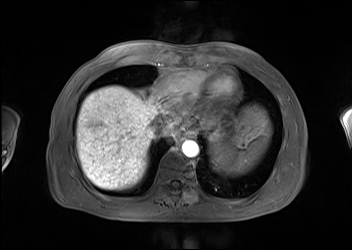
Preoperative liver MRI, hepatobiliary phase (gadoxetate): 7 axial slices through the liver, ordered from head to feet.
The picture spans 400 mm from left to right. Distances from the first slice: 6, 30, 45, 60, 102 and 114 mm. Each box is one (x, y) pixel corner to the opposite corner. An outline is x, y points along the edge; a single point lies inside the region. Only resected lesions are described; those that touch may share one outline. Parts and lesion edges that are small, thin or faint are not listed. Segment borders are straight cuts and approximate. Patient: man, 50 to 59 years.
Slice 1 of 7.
Seen here: Couinaud segments IV, VII and VIII. Lesion at (86, 119) to (103, 128), in Couinaud segment VIII, longest diameter 21 mm here, darker than the surrounding parenchyma.
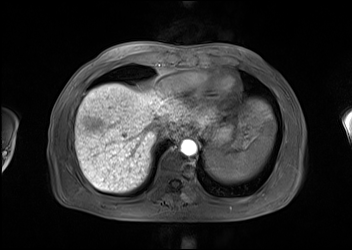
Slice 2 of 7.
Seen here: Couinaud segments II, IV, VII and VIII. Lesion at (79, 114) to (108, 134), lying in Couinaud segment VIII, 35 mm across on this slice, hypointense to the surrounding liver.
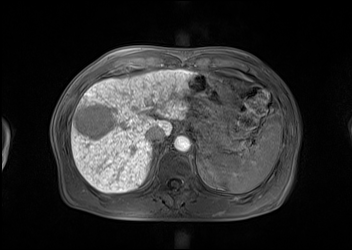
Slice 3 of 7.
Seen here: Couinaud segments I, II, IV, VII and VIII. Lesion at (73, 103) to (115, 140), lying in Couinaud segment VIII, longest diameter 49 mm here, darker than the surrounding parenchyma.
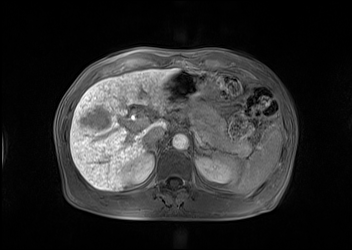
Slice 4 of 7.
Seen here: Couinaud segments I, III, IV, V and VI. Lesion at (80, 104) to (112, 131), located in Couinaud segment V, measuring 38 mm on this slice, darker than the surrounding parenchyma.
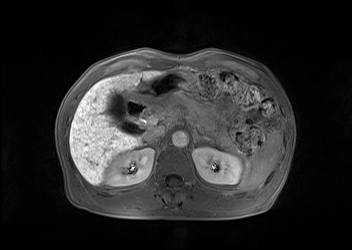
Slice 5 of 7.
Seen here: Couinaud segments III, IV, V and VI.
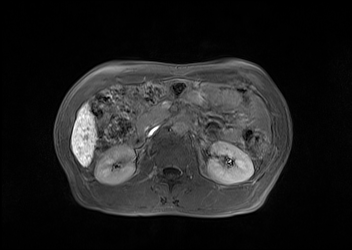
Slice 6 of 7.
Seen here: the liver.
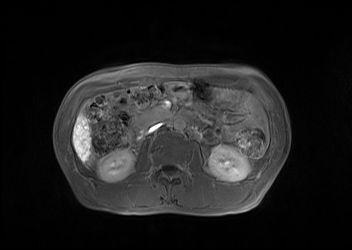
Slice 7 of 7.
Seen here: the liver.
Overall: lesion in Couinaud segment VIII with extension into Couinaud segment V, up to 49 mm across; later resected. Pathology after resection: hepatocellular carcinoma. Non-tumoral liver on pathology: fibrosis or cirrhosis.